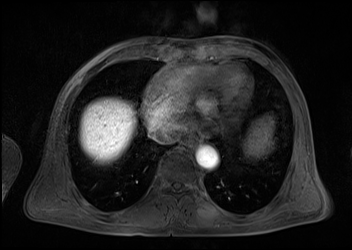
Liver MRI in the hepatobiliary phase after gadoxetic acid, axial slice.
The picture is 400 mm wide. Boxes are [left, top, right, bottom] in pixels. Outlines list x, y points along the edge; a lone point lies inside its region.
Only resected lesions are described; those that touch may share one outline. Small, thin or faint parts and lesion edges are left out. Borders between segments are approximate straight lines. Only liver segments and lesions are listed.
Segment VII lies at (106, 152). Segment VIII is seen at (104, 119).
No resected lesion lies on this slice.